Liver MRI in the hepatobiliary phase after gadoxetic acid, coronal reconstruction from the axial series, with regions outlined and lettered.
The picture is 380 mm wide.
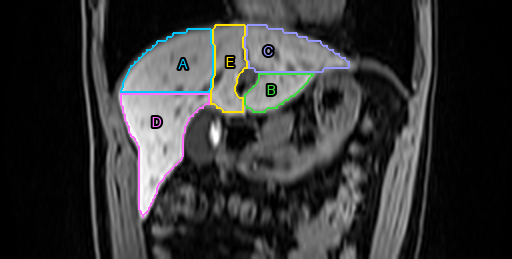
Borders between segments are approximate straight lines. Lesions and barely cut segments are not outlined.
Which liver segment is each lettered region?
A: Couinaud segment VIII
B: Couinaud segment III
C: Couinaud segment II
D: Couinaud segment V
E: Couinaud segment IV